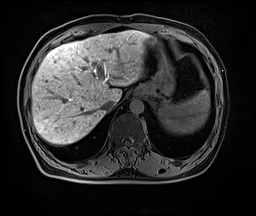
Gd-EOB-DTPA MRI, hepatobiliary phase, before liver resection, transverse slice.
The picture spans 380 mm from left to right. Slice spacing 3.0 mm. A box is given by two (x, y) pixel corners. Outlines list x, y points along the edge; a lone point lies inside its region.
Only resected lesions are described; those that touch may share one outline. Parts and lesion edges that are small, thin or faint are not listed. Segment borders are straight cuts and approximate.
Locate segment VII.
Outline (100, 108) (105, 112) (103, 116) (86, 134) (73, 142) (51, 142) (44, 138) (35, 126) (35, 123) (76, 115).
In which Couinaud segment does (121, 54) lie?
Segment II.
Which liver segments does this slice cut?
Segments I, II, IV, VII and VIII.
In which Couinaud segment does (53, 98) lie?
Segment VIII.